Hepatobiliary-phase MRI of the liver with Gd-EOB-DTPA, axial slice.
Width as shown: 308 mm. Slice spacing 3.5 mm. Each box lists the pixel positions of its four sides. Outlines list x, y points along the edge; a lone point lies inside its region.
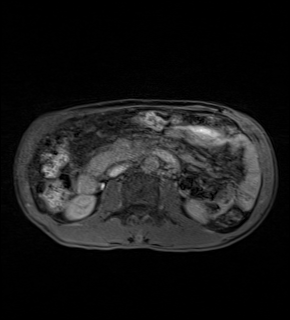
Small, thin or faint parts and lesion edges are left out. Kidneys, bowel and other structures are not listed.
{"right paraspinal muscle group (erector spinae)": "(111, 231)", "left paraspinal muscle group (erector spinae)": "left=143, top=221, right=221, bottom=245"}